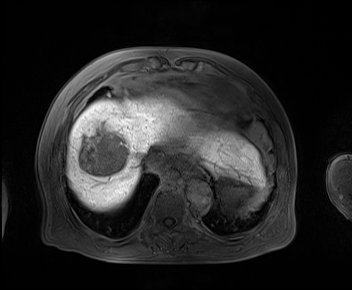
Gd-EOB-DTPA MRI, hepatobiliary phase, before liver resection, axial slice.
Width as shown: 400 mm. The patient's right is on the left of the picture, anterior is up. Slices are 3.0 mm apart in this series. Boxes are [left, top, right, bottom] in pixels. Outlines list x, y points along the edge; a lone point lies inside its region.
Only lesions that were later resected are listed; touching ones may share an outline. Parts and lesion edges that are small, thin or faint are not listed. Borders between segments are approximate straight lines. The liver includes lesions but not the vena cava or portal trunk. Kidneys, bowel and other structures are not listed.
The liver occupies outline 138,99 168,100 190,113 202,130 225,130 242,137 257,151 265,179 264,186 259,188 234,176 212,171 201,160 194,145 179,135 152,142 143,152 138,162 138,181 123,202 110,209 94,209 87,205 75,192 67,172 69,138 74,122 85,109 99,100 123,104. The spleen lies at [222, 188, 246, 205]. The focal liver lesion is seen at [79, 121, 129, 177], lying in Couinaud segment VIII, longest diameter 66 mm here, hypointense to the surrounding liver.